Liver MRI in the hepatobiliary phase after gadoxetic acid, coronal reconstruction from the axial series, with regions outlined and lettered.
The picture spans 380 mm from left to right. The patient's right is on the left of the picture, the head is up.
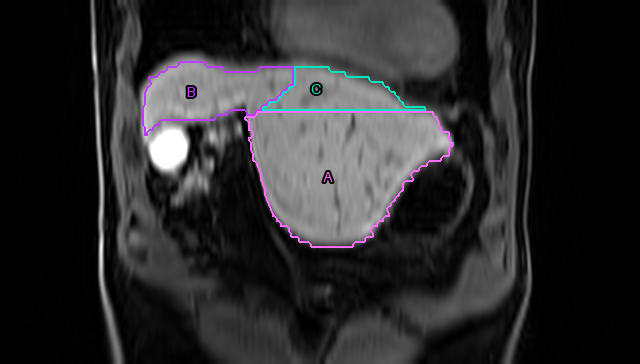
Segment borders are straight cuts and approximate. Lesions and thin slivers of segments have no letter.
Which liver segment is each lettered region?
A: S3
B: S4
C: S2